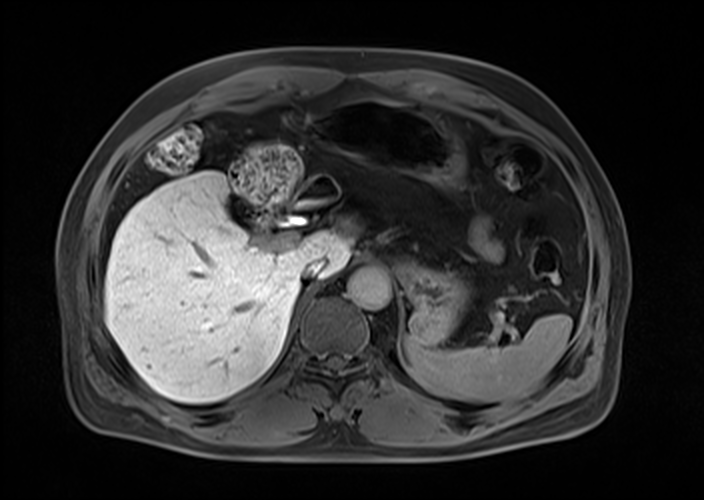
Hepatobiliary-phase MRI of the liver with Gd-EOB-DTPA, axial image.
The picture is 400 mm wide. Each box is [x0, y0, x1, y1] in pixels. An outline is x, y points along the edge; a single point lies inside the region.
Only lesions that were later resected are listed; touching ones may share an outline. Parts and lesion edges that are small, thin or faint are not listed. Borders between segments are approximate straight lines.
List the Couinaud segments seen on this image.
Segments I, V and VI.
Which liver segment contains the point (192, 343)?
Segment VI.
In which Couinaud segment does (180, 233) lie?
Segment V.